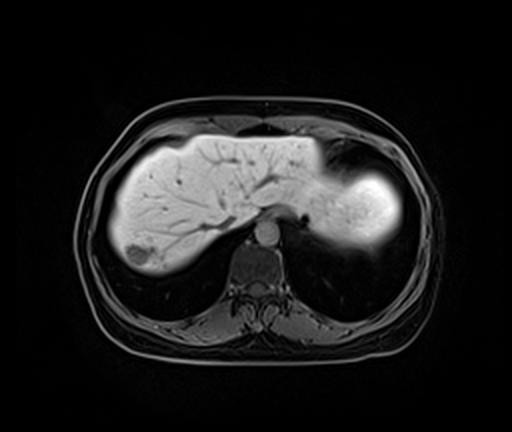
Liver MRI in the hepatobiliary phase after gadoxetic acid, transverse slice.
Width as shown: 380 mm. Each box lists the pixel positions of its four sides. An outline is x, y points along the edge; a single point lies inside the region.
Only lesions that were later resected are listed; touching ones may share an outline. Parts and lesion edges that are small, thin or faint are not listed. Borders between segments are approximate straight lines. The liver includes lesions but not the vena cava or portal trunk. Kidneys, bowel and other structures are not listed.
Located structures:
- Liver: left=110, top=134, right=399, bottom=271
- Liver lesion: left=124, top=236, right=167, bottom=267; located in Couinaud segment VII; measuring 34 mm on this slice